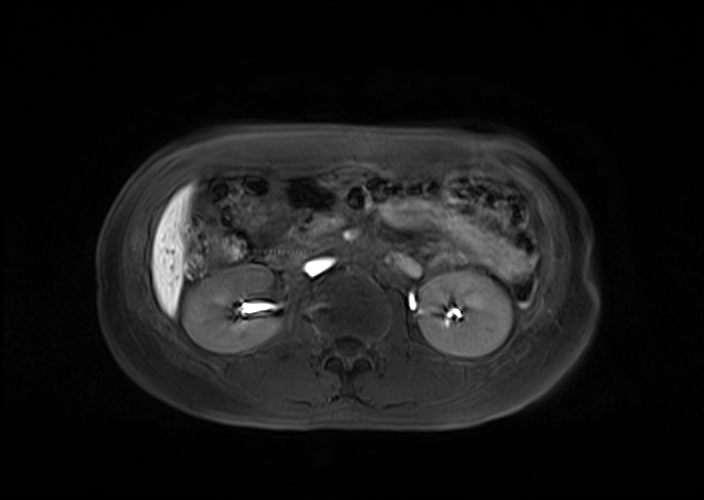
Liver MRI in the hepatobiliary phase after gadoxetic acid, axial slice.
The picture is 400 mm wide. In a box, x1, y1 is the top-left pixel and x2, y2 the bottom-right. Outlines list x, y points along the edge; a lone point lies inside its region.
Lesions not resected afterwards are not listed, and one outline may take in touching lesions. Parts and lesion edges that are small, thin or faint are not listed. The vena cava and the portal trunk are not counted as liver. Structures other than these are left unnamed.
Anatomy and findings:
- Liver: x1=152 y1=184 x2=191 y2=315
- Right paraspinal musculature: (284, 381)
- Left paraspinal musculature: (399, 380)